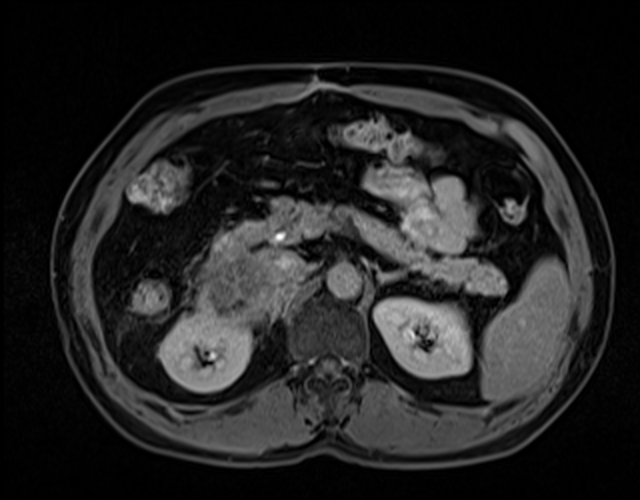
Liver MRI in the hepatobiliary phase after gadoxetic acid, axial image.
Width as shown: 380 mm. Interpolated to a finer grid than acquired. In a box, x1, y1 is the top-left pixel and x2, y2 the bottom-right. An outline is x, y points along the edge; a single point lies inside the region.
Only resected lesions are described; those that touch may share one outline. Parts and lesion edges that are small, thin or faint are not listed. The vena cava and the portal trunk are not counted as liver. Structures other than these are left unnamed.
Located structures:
- Spleen: outline 546,260 559,264 567,286 567,309 561,333 529,383 513,393 500,395 499,399 490,399 484,393 486,332 494,320 503,316 522,297 528,278
- Right back muscle group (paraspinal): outline 278,386 287,386 296,404 308,392 317,396 321,421 309,430 313,436 309,441 297,445 284,441 279,447 268,445 261,453 240,453 200,445 178,427 188,422 237,418
- Left back muscle group (paraspinal): outline 368,382 379,382 399,392 399,401 418,414 477,418 483,422 483,429 467,443 431,451 368,447 344,429 349,413 339,423 334,417 334,404 344,392 358,408 362,405 360,390
- Focal liver lesion: outline 240,248 247,248 258,256 291,254 301,264 301,275 295,280 295,291 287,298 285,307 253,329 240,329 216,319 202,309 194,293 194,276 198,268 220,252; measuring 66 mm on this slice